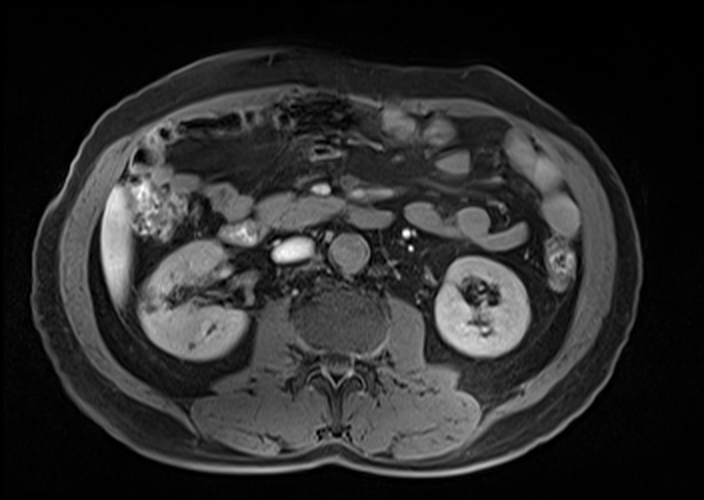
Gd-EOB-DTPA MRI, hepatobiliary phase, before liver resection, axial slice.
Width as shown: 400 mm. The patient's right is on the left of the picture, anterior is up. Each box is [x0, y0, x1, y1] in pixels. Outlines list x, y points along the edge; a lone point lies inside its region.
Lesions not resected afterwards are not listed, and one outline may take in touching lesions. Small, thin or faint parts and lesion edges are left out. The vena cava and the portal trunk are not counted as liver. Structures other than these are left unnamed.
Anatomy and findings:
- Liver: outline 116,184 123,188 123,203 127,214 127,247 129,248 127,263 125,264 125,283 121,290 123,296 123,305 121,307 114,303 114,296 108,285 104,256 102,255 102,220 104,219 108,198 114,191
- Right paraspinal muscle group: outline 264,384 277,384 292,396 309,388 323,398 327,425 315,430 315,445 292,449 280,439 273,453 260,453 230,445 204,431 196,417 200,404 253,394
- Left paraspinal muscle group: outline 394,390 418,398 453,400 463,396 475,404 481,416 479,425 469,439 443,455 398,457 393,449 366,451 358,447 344,411 344,402 356,394 379,398 380,394